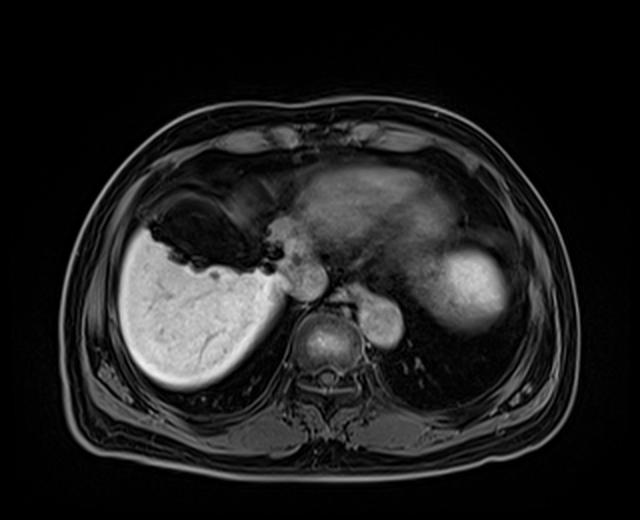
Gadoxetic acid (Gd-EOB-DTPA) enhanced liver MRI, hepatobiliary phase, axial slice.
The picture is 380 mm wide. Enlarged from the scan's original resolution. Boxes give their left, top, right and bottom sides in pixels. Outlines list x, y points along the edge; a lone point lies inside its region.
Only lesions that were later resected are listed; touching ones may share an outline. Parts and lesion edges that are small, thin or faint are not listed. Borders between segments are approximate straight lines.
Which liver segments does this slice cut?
Couinaud segments II, IV, VII and VIII.
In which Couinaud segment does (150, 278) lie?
Couinaud segment VIII.
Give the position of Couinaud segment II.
left=428, top=254, right=503, bottom=319.
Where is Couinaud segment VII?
Outline (276, 278) (285, 278) (287, 287) (279, 292) (267, 321) (249, 347) (221, 375) (197, 385) (172, 385) (150, 375) (134, 359) (122, 331) (120, 314).